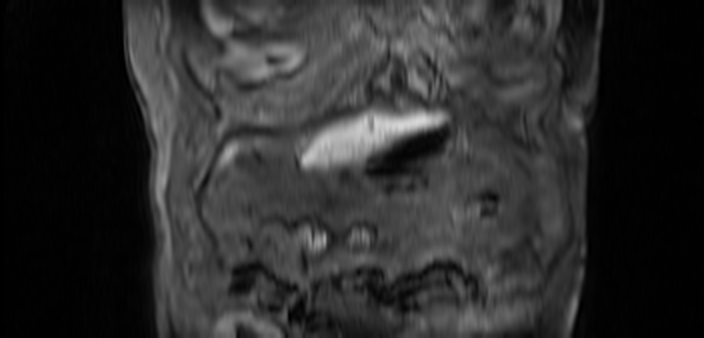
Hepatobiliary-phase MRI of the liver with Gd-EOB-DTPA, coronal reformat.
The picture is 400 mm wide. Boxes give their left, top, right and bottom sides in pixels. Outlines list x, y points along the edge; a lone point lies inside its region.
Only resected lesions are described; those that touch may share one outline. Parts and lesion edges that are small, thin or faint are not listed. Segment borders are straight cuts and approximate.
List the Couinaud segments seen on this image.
Segment III.
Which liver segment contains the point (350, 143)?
Segment III (left lateral section, inferior).